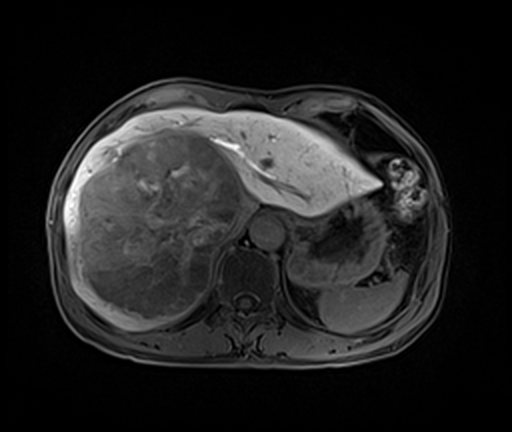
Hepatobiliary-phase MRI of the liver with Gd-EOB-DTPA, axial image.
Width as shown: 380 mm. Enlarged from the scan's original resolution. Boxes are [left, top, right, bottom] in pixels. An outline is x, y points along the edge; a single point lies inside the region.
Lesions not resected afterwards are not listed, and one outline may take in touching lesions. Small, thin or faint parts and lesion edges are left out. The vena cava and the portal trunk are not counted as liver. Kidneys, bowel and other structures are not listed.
{"liver": "outline 180,106 210,112 257,110 289,118 331,140 368,176 379,178 381,185 319,213 302,213 291,205 260,199 249,217 240,217 221,240 211,285 203,297 191,309 155,327 130,329 92,309 72,287 66,263 68,192 86,154 104,136 119,132 138,114", "spleen": "outline 400,272 407,274 403,293 381,319 353,331 336,331 322,319 318,302 324,294 334,290 369,290 379,286 380,282 391,280", "lesion": "outline 166,130 193,130 209,136 239,174 243,197 233,227 213,252 207,291 191,309 175,317 146,321 116,311 84,285 78,273 84,233 82,204 90,180 105,172 118,152 134,138; longest diameter 147 mm here; hypointense relative to the liver"}